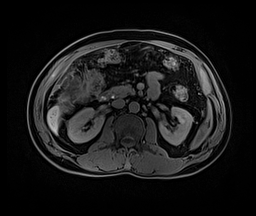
Preoperative liver MRI, hepatobiliary phase (gadoxetate), axial image.
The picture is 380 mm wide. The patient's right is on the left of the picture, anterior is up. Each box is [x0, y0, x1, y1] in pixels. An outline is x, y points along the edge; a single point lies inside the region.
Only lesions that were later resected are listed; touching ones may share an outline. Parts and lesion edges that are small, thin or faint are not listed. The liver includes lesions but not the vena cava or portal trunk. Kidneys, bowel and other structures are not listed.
The liver is seen at outline 74,75 78,76 85,82 88,90 88,95 85,98 77,99 74,104 74,108 56,117 55,132 57,136 51,130 47,120 47,113 48,110 51,107 55,106 56,103 59,100 59,97 63,91 63,86 66,79 70,78. The spleen occupies outline 203,125 205,125 205,131 202,135 201,139 199,141 197,141 196,139. The right paraspinal muscle group (erector spinae) lies at [77, 149, 124, 169]. The left paraspinal muscle group (erector spinae) lies at [131, 151, 183, 173]. Liver lesion: [59, 75, 88, 102], longest diameter 48 mm here.